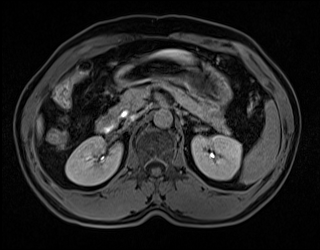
Preoperative liver MRI, hepatobiliary phase (gadoxetate), axial slice.
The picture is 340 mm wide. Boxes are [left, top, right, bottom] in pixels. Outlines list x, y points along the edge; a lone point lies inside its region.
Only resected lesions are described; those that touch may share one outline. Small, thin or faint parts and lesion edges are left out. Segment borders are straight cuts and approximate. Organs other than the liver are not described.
Segment III lies at outline 168,49 175,49 176,50 184,51 189,55 189,57 187,59 177,59 170,56 156,54 162,50 167,50.
This slice passes through no resected lesion.